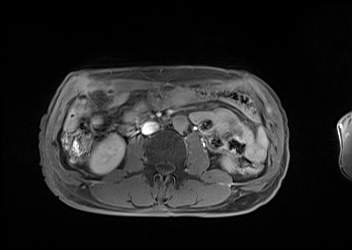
Liver MRI in the hepatobiliary phase after gadoxetic acid, transverse slice.
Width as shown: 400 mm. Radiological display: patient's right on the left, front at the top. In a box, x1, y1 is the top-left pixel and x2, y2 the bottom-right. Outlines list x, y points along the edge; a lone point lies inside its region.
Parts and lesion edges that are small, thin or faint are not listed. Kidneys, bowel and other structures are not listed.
The right back muscle group (paraspinal) is seen at x1=94 y1=177 x2=157 y2=206. Left back muscle group (paraspinal): x1=165 y1=181 x2=228 y2=206.